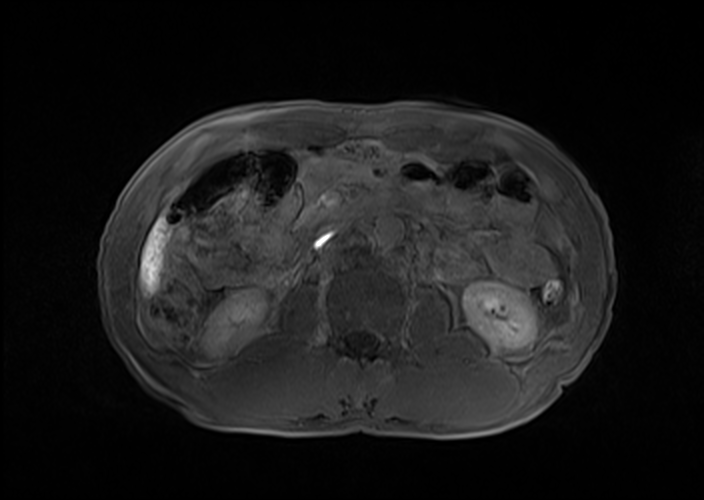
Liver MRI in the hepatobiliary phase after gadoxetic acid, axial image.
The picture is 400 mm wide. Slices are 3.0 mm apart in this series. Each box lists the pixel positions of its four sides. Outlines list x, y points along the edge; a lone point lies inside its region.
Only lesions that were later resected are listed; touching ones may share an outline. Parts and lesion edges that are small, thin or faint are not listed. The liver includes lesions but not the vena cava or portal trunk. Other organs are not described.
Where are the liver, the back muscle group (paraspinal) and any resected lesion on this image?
The liver occupies left=140, top=216, right=171, bottom=297. The right back muscle group (paraspinal) is seen at (296, 388). The left back muscle group (paraspinal) occupies left=362, top=360, right=511, bottom=423.